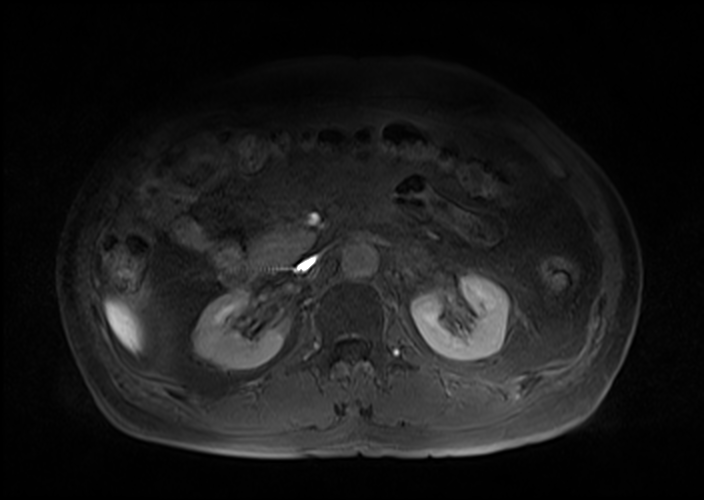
Liver MRI in the hepatobiliary phase after gadoxetic acid, axial slice.
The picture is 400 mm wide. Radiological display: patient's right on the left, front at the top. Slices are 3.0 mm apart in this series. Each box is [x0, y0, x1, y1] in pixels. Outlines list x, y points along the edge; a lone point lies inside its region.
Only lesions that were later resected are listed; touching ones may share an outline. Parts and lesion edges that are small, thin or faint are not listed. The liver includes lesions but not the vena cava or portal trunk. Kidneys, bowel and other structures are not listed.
The liver occupies [104, 296, 143, 351]. The right paraspinal muscle group (erector spinae) lies at (298, 402). Left paraspinal muscle group (erector spinae): (413, 398).
No lesion that was later resected is cut by this slice.